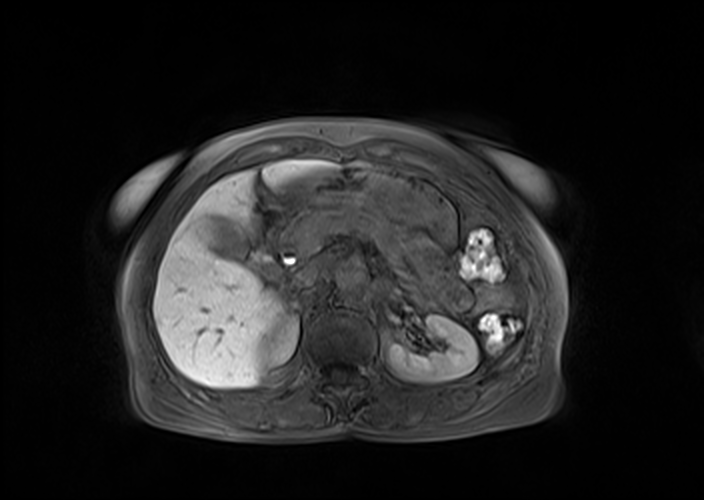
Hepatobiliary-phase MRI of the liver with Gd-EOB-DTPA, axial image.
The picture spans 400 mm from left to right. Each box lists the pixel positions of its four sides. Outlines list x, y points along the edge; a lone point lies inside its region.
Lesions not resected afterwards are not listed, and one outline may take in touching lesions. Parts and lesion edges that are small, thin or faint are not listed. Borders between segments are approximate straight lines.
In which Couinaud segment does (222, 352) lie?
Segment VI.
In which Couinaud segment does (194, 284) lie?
Segment V.
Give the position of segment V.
Outline (188, 210) (211, 226) (209, 241) (205, 244) (208, 248) (228, 262) (247, 268) (268, 292) (273, 293) (160, 337) (154, 319) (158, 270) (168, 240).
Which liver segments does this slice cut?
Segments III, IV, V and VI.
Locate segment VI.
Outline (272, 294) (279, 298) (281, 305) (257, 352) (255, 387) (210, 387) (184, 375) (172, 365) (162, 345) (164, 336).
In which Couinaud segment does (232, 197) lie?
Segment IV.